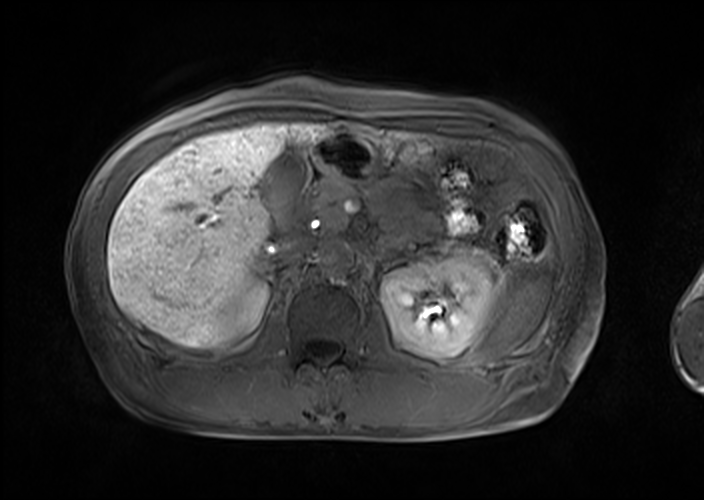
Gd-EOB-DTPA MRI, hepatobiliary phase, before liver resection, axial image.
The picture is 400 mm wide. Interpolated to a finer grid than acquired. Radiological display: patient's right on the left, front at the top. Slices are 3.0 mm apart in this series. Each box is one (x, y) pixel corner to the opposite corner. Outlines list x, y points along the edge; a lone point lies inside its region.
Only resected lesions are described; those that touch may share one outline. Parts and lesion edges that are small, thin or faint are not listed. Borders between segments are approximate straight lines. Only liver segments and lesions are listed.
Located structures:
- Segment 4: outline 274,124 311,124 312,126 329,126 331,131 328,131 327,133 320,133 311,141 304,141 303,143 284,143 282,136 278,133 278,130
- Segment 5: outline 248,124 273,124 285,144 285,149 263,175 247,186 247,191 255,194 267,214 267,231 140,179 146,170 189,144 190,140
- Segment 6: outline 136,180 145,180 265,230 253,254 255,267 237,298 235,333 229,339 207,347 172,343 154,333 137,317 132,317 116,301 108,281 110,226 116,210
No lesion that was later resected is cut by this slice.